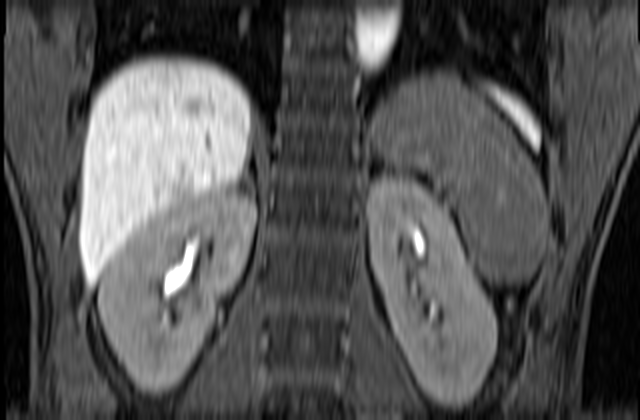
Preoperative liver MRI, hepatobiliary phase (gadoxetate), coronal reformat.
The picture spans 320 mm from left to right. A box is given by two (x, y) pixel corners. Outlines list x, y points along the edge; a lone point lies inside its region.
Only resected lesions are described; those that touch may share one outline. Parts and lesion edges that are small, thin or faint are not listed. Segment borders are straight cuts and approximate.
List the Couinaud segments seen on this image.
Segments II, VI and VII.
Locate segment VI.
Outline (84, 182) (223, 182) (223, 187) (207, 188) (204, 195) (187, 195) (184, 202) (173, 202) (170, 209) (161, 209) (158, 216) (149, 216) (113, 257) (105, 260) (97, 278) (87, 279) (80, 250).
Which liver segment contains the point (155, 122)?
Segment VII.